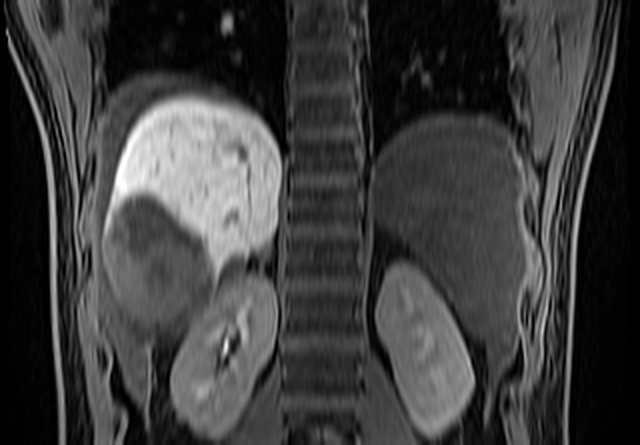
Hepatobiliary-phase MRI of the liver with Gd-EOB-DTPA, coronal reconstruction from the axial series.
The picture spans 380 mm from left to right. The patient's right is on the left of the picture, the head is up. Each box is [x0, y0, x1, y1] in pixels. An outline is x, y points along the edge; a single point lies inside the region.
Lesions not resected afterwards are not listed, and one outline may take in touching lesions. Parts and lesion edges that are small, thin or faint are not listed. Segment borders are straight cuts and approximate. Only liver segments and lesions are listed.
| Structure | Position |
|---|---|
| S6 | outline 112,202 277,202 277,221 262,247 233,252 221,264 215,297 204,313 192,313 180,323 121,323 114,294 106,286 102,256 104,223 |
| S7 | outline 173,96 202,96 205,101 222,101 225,106 238,106 241,111 252,111 259,117 277,147 281,168 277,201 112,201 118,168 134,127 153,106 158,106 161,101 170,101 |
| focal liver lesion | outline 117,187 121,192 148,187 172,212 181,213 183,223 199,228 215,269 215,297 204,313 192,313 180,323 120,322 102,256 104,223; lying in S6; 91 mm across on this slice; darker than the surrounding parenchyma |